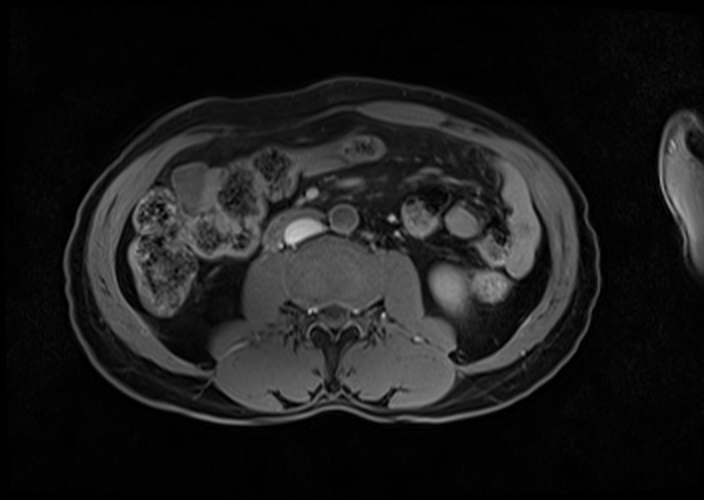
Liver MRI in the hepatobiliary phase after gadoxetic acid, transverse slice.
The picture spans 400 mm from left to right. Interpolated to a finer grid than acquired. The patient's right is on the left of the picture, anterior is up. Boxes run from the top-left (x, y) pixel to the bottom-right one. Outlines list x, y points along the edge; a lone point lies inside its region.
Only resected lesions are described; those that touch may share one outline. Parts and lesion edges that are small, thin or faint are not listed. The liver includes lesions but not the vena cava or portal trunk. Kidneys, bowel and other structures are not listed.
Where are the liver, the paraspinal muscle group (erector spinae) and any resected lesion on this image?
The liver is seen at (196, 206). The right paraspinal muscle group (erector spinae) lies at (216, 338) to (321, 407). The left paraspinal muscle group (erector spinae) lies at (340, 336) to (449, 409).
This slice passes through no resected lesion.